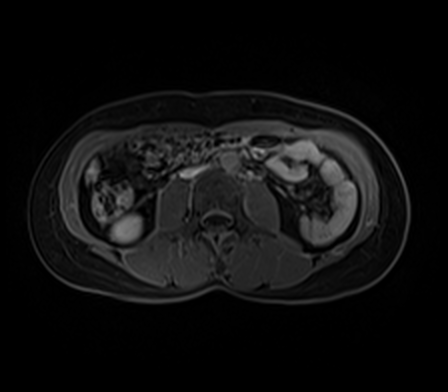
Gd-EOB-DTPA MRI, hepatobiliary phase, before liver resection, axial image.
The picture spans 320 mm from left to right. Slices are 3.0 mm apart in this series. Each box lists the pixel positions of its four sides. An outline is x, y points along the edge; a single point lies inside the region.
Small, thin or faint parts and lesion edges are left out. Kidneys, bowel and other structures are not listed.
The right paraspinal muscle group lies at left=122, top=238, right=211, bottom=287. The left paraspinal muscle group is seen at left=226, top=238, right=311, bottom=289.